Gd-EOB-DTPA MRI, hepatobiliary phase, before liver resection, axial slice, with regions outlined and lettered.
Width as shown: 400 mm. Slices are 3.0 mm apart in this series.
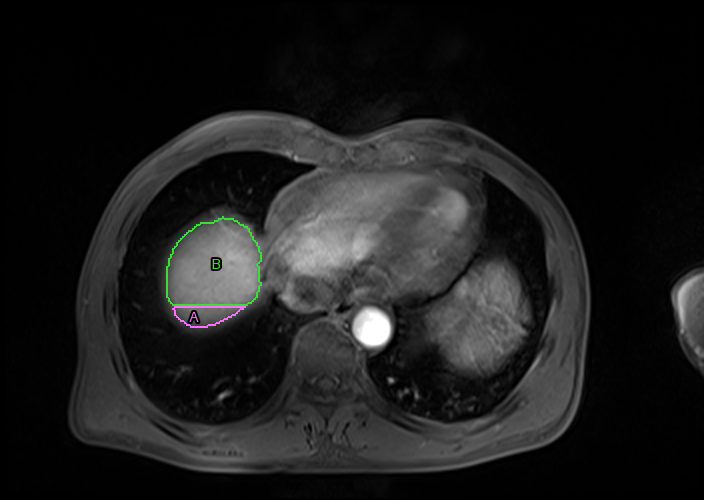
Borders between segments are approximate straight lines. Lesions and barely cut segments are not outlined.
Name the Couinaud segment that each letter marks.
A: segment VII
B: segment VIII